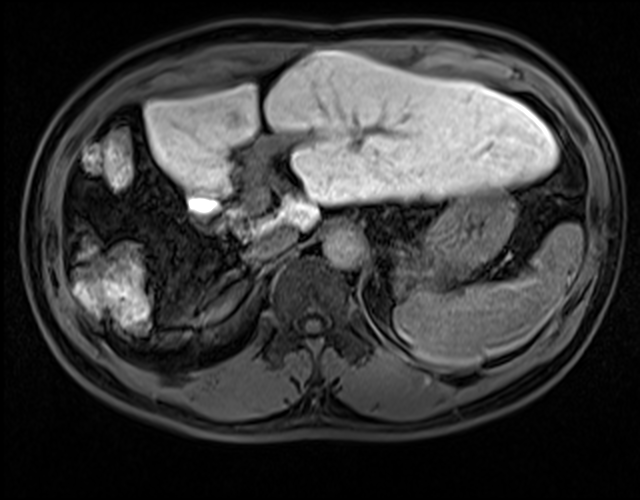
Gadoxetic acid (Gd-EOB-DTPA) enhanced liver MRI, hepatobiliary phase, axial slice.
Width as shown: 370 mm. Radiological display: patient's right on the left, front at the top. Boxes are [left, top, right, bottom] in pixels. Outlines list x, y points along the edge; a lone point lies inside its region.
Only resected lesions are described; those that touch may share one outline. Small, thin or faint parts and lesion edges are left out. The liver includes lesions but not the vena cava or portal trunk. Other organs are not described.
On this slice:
- Liver: [146, 84, 259, 195] and [266, 52, 557, 229]
- Spleen: outline 564,226 579,232 579,265 553,307 521,337 503,347 469,355 432,355 400,329 396,314 412,300 451,304 470,294 517,284 530,275 548,236
- Lesion: [222, 110, 247, 131]; longest diameter 15 mm here